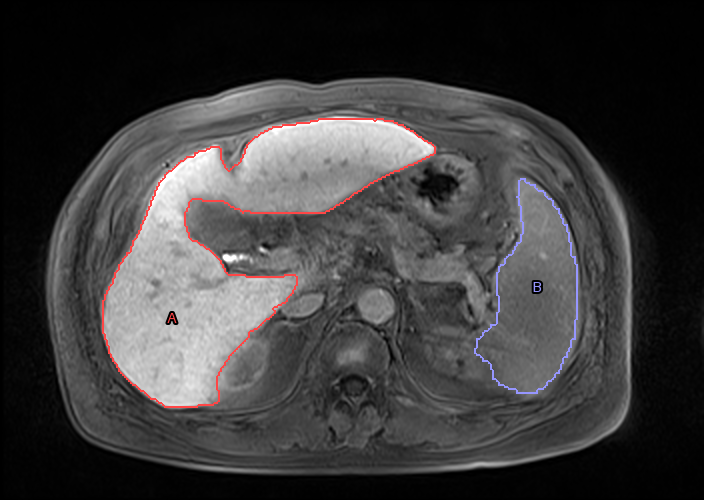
Hepatobiliary-phase MRI of the liver with Gd-EOB-DTPA, transverse slice, with lettered outlines.
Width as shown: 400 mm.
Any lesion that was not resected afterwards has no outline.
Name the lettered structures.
A: liver
B: spleen